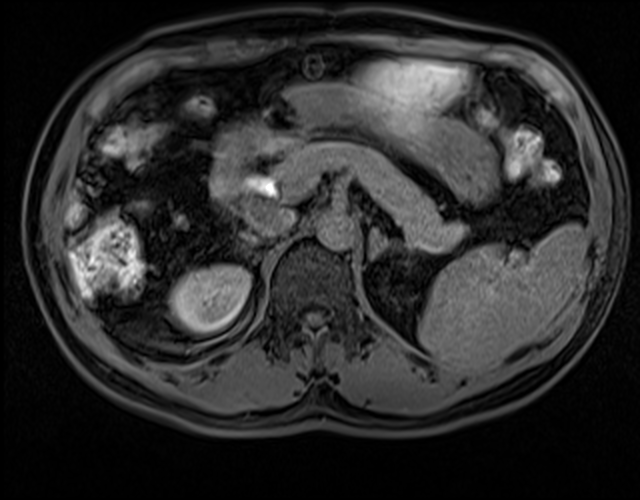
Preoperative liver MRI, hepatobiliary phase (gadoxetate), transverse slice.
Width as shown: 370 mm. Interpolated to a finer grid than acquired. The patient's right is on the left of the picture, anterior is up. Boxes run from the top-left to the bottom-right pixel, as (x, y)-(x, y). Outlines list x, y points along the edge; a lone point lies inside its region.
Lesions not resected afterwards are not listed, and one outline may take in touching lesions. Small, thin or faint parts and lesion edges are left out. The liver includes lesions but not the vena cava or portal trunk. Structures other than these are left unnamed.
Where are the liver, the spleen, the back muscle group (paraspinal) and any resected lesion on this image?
The liver occupies (366, 64)-(457, 125). Spleen: (422, 226)-(581, 363). The right back muscle group (paraspinal) occupies (178, 342)-(311, 405). The left back muscle group (paraspinal) lies at (322, 342)-(463, 407).
No lesion that was later resected is cut by this slice.